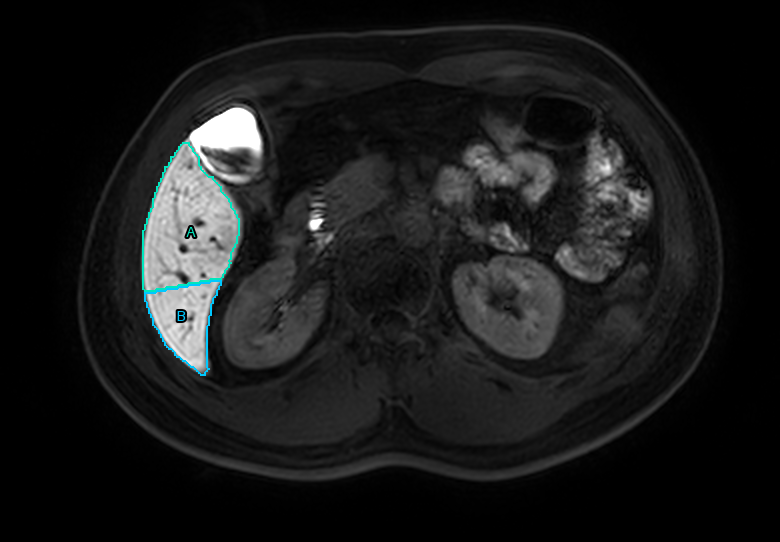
Gadoxetic acid (Gd-EOB-DTPA) enhanced liver MRI, hepatobiliary phase, axial slice, with regions outlined and lettered.
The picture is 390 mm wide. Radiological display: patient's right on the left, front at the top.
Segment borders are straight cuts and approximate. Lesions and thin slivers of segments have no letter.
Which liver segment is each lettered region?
A: segment 5
B: segment 6